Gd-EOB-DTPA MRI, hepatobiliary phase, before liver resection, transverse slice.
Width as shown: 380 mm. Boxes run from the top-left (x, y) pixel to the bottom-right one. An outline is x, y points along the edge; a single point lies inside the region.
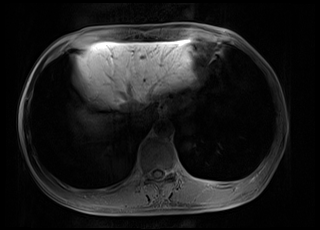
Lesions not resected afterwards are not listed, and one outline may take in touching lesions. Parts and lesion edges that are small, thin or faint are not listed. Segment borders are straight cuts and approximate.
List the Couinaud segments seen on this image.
S2, S4 and S8.
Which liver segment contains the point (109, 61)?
S4.
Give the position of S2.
(128, 40) to (194, 100).
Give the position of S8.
Outline 78,56 81,57 89,69 103,83 124,98 121,103 116,106 101,106 87,98 77,79.
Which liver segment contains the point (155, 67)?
S2.
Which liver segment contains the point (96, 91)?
S8.